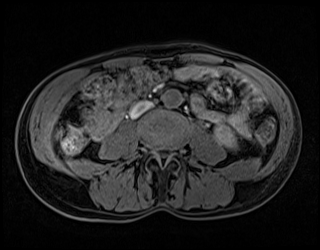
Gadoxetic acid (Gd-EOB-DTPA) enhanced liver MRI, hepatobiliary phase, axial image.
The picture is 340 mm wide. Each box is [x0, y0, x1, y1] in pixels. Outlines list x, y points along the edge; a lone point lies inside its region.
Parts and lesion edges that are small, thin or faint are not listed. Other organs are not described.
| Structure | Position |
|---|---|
| right back muscle group (paraspinal) | [89, 178, 153, 211] |
| left back muscle group (paraspinal) | [172, 174, 233, 208] |